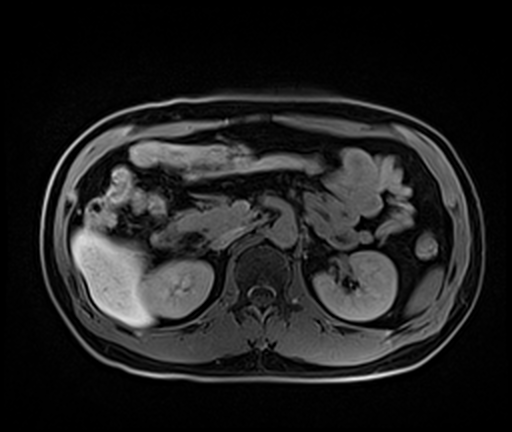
Liver MRI in the hepatobiliary phase after gadoxetic acid, transverse slice.
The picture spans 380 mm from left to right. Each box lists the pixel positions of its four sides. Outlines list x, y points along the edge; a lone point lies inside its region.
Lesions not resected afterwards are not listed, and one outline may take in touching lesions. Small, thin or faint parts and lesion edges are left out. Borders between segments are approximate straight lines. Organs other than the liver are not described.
Segment V is seen at left=72, top=232, right=143, bottom=275. Segment VI is seen at left=88, top=268, right=155, bottom=327.
No resected lesion lies on this slice.